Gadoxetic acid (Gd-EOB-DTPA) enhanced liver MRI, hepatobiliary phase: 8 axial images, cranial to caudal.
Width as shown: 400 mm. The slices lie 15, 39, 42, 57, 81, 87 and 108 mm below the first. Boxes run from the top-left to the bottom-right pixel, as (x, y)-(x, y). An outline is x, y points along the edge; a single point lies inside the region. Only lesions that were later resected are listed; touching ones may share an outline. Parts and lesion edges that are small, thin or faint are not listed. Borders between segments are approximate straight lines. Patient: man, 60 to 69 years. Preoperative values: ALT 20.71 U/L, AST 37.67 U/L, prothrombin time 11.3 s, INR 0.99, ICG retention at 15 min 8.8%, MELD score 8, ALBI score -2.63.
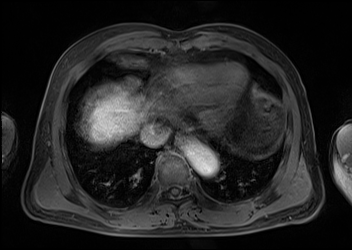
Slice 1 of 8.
Seen here: segments IV and VIII.
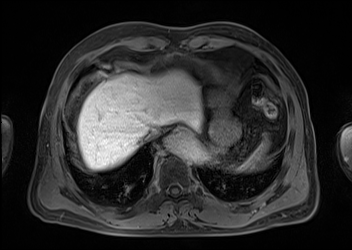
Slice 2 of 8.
Seen here: segments II, IV, VII and VIII.
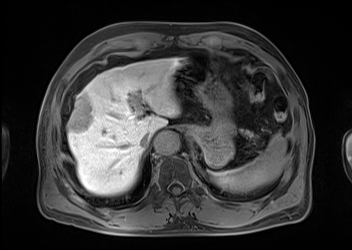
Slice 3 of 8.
Seen here: segments I, III, IV, VII and VIII. Lesion at (67, 91)-(93, 133), located in segment VIII, extending into segment IV, measuring 52 mm on this slice, hypointense relative to the liver.
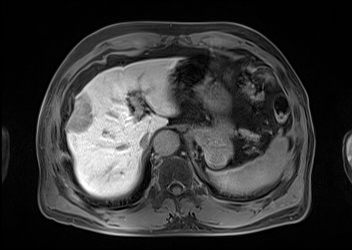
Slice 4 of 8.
Seen here: segments I, III, IV, VII and VIII. Lesion at (67, 91)-(93, 132), in segment VIII, extending into segment IV, measuring 49 mm on this slice, darker than the surrounding parenchyma.
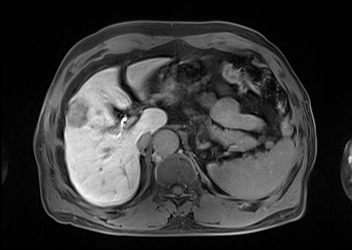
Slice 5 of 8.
Seen here: segments I, III, IV, V and VI. Lesion at (67, 97)-(87, 127), in segment V, longest diameter 36 mm here, darker than the surrounding parenchyma.
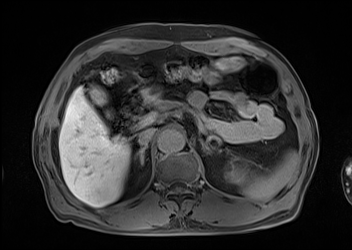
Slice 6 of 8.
Seen here: segments V and VI.
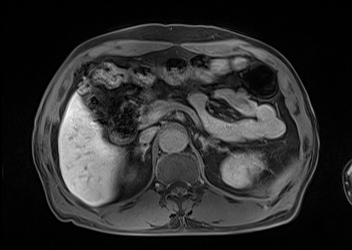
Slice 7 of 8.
Seen here: segments V and VI.
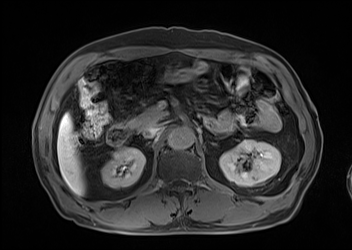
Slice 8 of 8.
Seen here: the liver.
Summary: lesion in segments IV, V and VIII, up to 52 mm across; later resected. Pathology after resection: hepatocellular carcinoma. Non-tumoral liver on pathology: fibrosis or cirrhosis.
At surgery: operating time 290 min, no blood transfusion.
Outcome: no grade B/C post-hepatectomy liver failure.